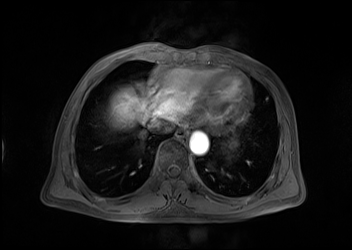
Liver MRI in the hepatobiliary phase after gadoxetic acid: 9 axial slices through the liver, ordered from head to feet.
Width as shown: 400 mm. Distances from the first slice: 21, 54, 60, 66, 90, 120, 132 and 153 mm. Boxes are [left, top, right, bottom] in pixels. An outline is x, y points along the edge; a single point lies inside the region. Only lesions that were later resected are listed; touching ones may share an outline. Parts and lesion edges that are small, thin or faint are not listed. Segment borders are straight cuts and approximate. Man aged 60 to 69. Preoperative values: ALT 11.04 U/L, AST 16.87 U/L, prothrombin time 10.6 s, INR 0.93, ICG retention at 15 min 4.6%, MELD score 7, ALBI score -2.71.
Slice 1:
Seen here: segments VII and VIII.
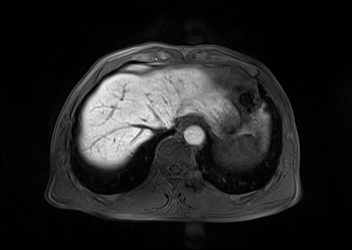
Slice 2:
Seen here: segments I, II, IV, VII and VIII.
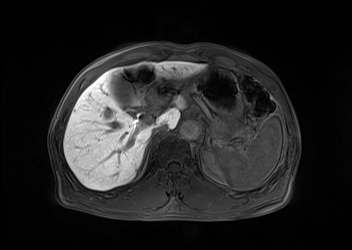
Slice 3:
Seen here: segments I, III, IV, VII and VIII. Liver lesion at [104, 107, 112, 118], located in segment VIII, longest diameter 14 mm here, hypointense to the surrounding liver.
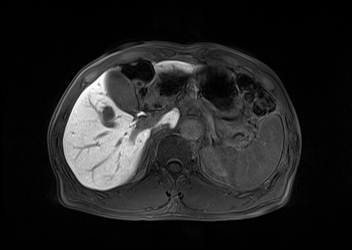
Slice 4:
Seen here: segments I, III, IV, V and VII. Liver lesion at [102, 105, 114, 122], located in segment V, longest diameter 21 mm here, hypointense relative to the liver.
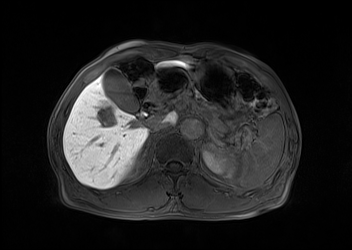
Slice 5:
Seen here: segments I, III, V and VI. Liver lesion at [98, 106, 116, 123], lying in segment V, longest diameter 25 mm here, hypointense to the surrounding liver.
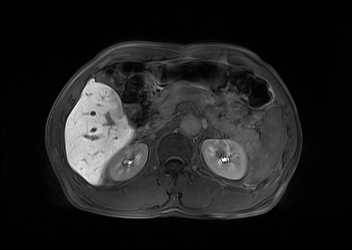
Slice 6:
Seen here: segments V and VI.
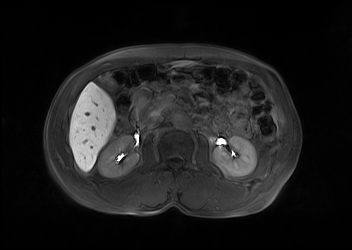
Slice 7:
Seen here: segments V and VI.
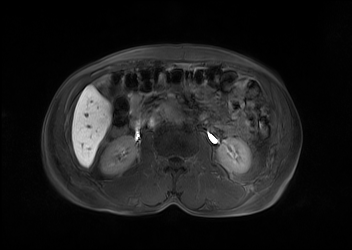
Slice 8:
Seen here: segments V and VI.
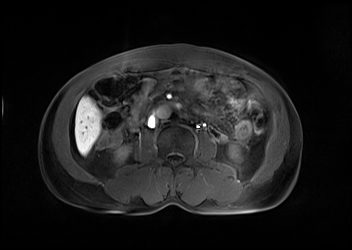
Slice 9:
Seen here: the liver.
Summary: liver lesion in segment V, up to 25 mm across; later resected. Histology of the resected specimen: hepatocellular carcinoma. Pathology of the surrounding liver: fibrosis or cirrhosis.
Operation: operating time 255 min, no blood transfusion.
No post-hepatectomy liver failure of grade B or C was recorded.